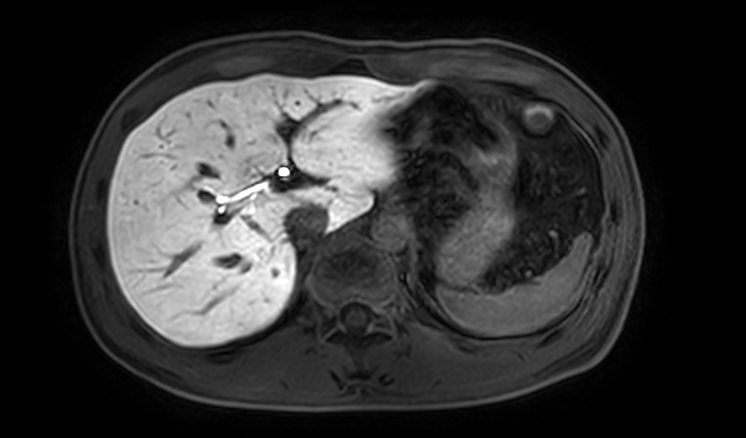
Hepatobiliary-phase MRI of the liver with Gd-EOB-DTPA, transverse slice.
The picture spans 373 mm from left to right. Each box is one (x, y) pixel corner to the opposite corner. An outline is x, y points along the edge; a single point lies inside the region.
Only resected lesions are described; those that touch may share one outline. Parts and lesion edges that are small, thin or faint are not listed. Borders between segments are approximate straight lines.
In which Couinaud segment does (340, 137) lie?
Segment 3.
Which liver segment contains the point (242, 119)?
Segment 4.
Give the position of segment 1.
Outline 338,178 349,178 373,188 373,205 331,231 326,231 328,212 325,209 315,205 290,209 286,205 286,198 291,198 298,190 325,186.
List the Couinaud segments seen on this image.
Segments 1, 3, 4, 5 and 6.
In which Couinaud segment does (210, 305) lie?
Segment 6.